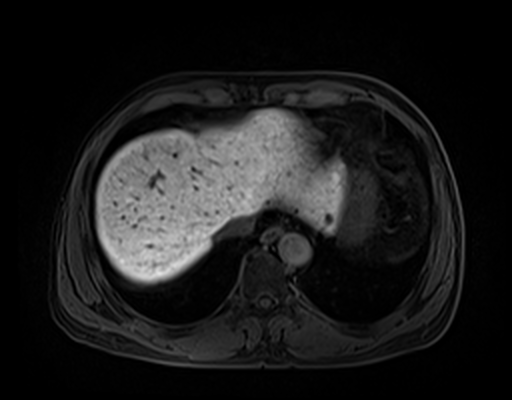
Preoperative liver MRI, hepatobiliary phase (gadoxetate), axial slice.
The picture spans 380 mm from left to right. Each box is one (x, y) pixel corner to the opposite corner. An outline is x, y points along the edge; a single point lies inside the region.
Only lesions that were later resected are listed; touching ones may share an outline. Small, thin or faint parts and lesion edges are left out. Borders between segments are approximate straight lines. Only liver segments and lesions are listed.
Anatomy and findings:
- Segment 2: outline 270,108 297,120 318,164 325,166 335,160 343,166 343,199 329,231 281,203 266,203 253,213 232,215 186,133 235,126 254,112
- Segment 4: outline 162,130 183,130 187,134 233,216 225,223 114,159 114,156 132,140
- Segment 7: outline 200,238 211,238 209,247 175,275 157,281 138,281 128,277 112,263 108,255
- Segment 8: outline 112,158 223,222 223,225 216,229 211,237 108,253 98,237 96,227 96,190 102,172
No resected lesion lies on this slice.